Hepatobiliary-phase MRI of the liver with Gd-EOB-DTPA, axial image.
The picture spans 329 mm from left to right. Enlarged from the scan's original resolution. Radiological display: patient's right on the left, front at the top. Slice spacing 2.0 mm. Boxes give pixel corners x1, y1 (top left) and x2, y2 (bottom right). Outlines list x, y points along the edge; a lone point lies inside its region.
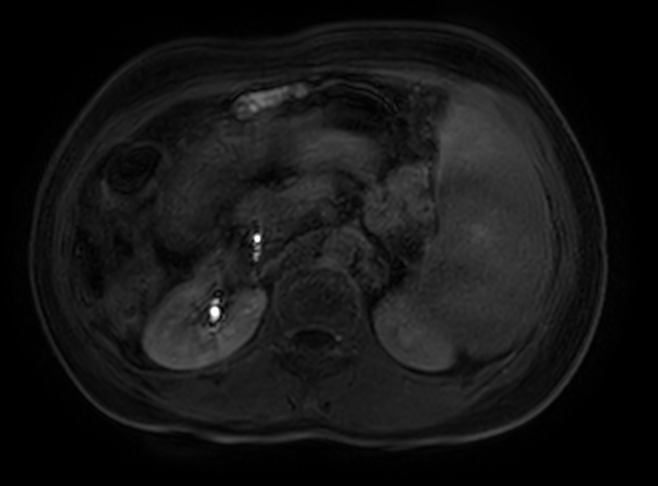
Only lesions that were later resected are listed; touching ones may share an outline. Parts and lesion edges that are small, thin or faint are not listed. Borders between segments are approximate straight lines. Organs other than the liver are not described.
{"segment 3": "outline 288,84 301,84 311,91 303,97 296,95 287,101 272,105 251,117 232,119 240,98 262,90 275,90"}
No lesion that was later resected is cut by this slice.